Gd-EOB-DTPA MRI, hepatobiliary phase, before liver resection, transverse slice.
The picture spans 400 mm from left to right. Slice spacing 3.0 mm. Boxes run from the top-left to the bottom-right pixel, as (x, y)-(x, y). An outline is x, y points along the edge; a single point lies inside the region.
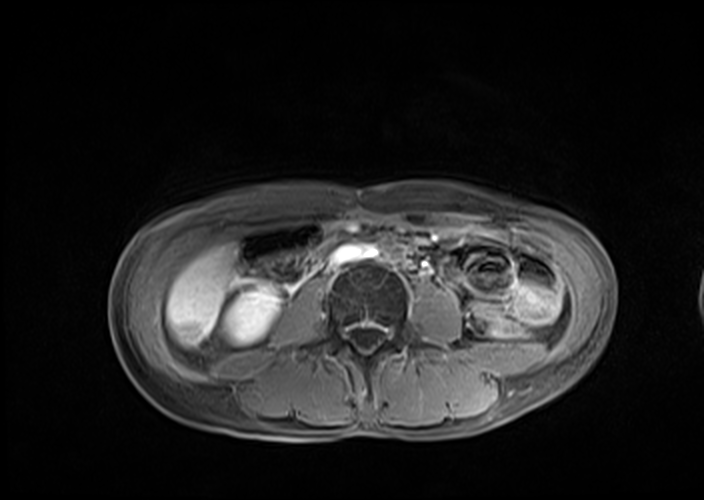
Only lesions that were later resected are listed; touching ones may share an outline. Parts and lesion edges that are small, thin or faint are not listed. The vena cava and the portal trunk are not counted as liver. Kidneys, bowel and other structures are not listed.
{"liver": "outline (234, 242) (239, 247) (233, 267) (225, 276) (227, 289) (215, 325) (199, 347) (180, 343) (166, 323) (166, 308) (174, 284) (200, 254) (218, 244)", "right paraspinal muscle group (erector spinae)": "outline (288, 354) (319, 360) (347, 380) (353, 392) (355, 410) (349, 421) (312, 421) (303, 415) (254, 415) (244, 407) (244, 384)", "left paraspinal muscle group (erector spinae)": "outline (412, 352) (449, 352) (485, 366) (495, 376) (497, 397) (489, 407) (469, 417) (445, 421) (392, 421) (384, 415) (386, 366) (388, 362) (407, 358)"}
No lesion that was later resected is cut by this slice.